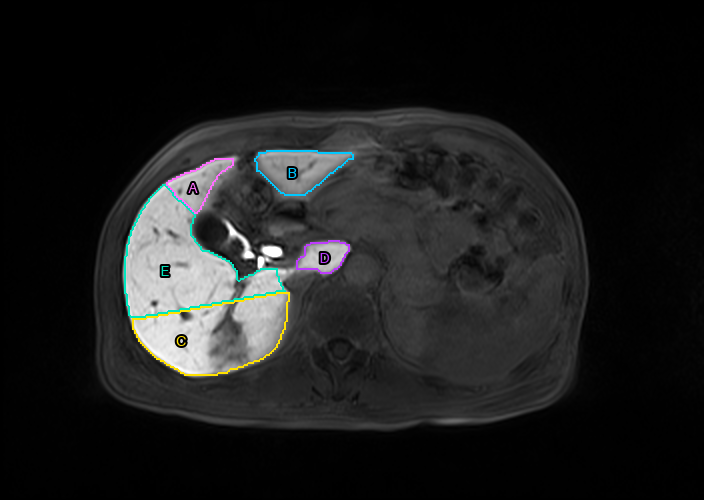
Preoperative liver MRI, hepatobiliary phase (gadoxetate), transverse slice, with lettered outlines.
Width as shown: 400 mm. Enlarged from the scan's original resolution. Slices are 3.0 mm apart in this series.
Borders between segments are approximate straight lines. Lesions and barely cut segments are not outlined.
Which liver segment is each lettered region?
A: segment 4
B: segment 3
C: segment 6
D: segment 1
E: segment 5